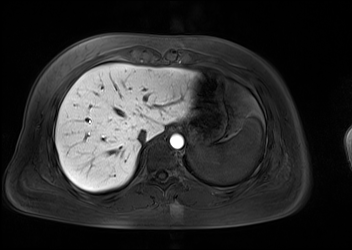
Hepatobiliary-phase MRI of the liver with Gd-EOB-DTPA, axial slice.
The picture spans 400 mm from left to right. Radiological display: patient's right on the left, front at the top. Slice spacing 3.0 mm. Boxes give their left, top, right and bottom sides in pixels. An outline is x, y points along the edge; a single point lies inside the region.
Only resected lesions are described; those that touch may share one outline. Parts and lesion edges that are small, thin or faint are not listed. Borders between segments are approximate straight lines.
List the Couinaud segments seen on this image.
S1, S2, S4, S7 and S8.
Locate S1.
Outline (144, 119) (149, 119) (163, 125) (163, 130) (149, 140) (146, 140) (146, 131) (141, 127) (141, 123).
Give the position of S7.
Outline (135, 138) (140, 146) (135, 158) (134, 168) (130, 176) (120, 185) (100, 190) (85, 189) (77, 185) (68, 177) (61, 164) (60, 157).
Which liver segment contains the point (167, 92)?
S2.